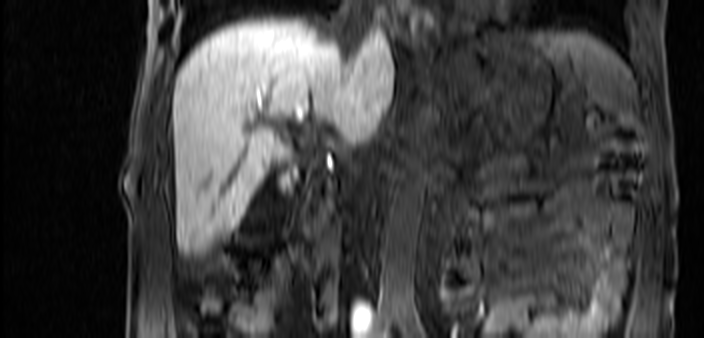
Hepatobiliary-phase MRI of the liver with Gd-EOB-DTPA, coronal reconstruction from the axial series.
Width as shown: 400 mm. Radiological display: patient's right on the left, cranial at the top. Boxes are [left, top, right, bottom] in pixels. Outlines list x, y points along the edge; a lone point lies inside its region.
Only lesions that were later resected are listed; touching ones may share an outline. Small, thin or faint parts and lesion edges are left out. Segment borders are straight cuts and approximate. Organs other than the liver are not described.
Segment I: (361, 102). Segment V: (218, 169). Segment VIII lies at (270, 71).
No lesion that was later resected is cut by this slice.